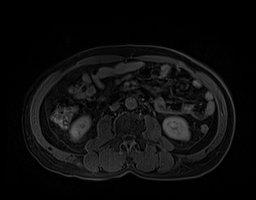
Hepatobiliary-phase MRI of the liver with Gd-EOB-DTPA, axial image.
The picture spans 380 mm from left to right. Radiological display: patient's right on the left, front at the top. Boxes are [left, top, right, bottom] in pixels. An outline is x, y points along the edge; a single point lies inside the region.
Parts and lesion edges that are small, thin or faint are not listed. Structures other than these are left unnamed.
{"right paraspinal muscle group": "[83, 149, 123, 171]", "left paraspinal muscle group": "[134, 145, 173, 173]"}